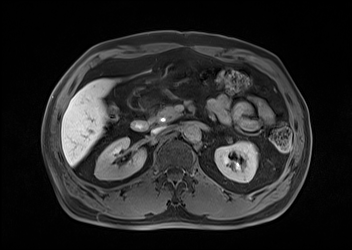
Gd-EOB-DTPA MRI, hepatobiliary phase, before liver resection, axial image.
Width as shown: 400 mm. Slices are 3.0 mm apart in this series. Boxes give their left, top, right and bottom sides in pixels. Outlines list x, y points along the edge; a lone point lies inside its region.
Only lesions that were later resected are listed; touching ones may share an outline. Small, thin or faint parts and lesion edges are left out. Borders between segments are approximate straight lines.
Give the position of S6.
left=61, top=134, right=99, bottom=166.
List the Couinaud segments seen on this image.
S4, S5 and S6.
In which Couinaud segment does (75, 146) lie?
S6.
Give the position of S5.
left=61, top=80, right=106, bottom=134.
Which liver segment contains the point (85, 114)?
S5.